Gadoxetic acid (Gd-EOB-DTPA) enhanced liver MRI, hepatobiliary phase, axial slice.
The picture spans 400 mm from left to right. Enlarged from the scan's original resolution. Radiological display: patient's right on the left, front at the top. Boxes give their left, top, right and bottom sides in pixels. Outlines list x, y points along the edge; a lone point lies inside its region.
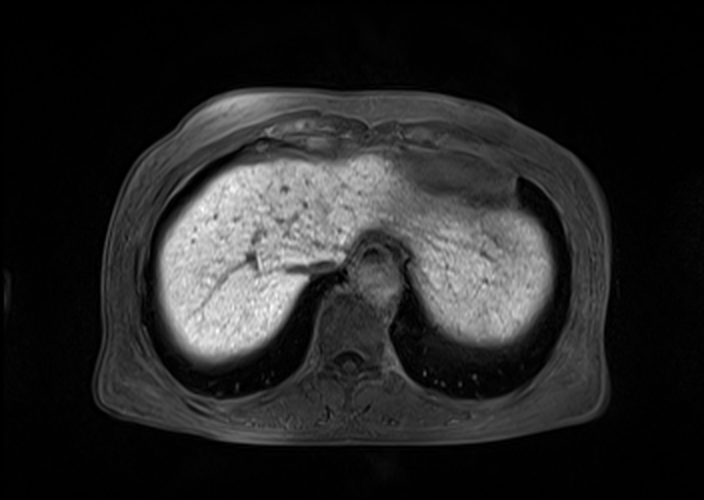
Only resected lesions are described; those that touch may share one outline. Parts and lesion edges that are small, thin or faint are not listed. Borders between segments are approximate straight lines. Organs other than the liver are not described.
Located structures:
- Segment 2: outline (362, 156) (385, 160) (422, 194) (449, 198) (470, 210) (517, 214) (541, 230) (551, 264) (549, 291) (511, 341) (478, 343) (452, 335) (426, 303) (418, 254) (391, 227) (370, 225) (341, 247) (334, 245) (342, 168)
- Segment 4: outline (276, 160) (343, 164) (335, 200) (331, 247) (320, 249) (312, 243) (230, 171)
- Segment 7: outline (282, 268) (297, 268) (305, 281) (277, 329) (261, 343) (221, 359) (208, 359) (188, 351) (176, 339) (162, 305) (162, 276)
- Segment 8: outline (226, 172) (231, 172) (315, 244) (321, 250) (319, 259) (301, 267) (162, 275) (160, 256) (170, 230) (206, 186)
This slice passes through no resected lesion.